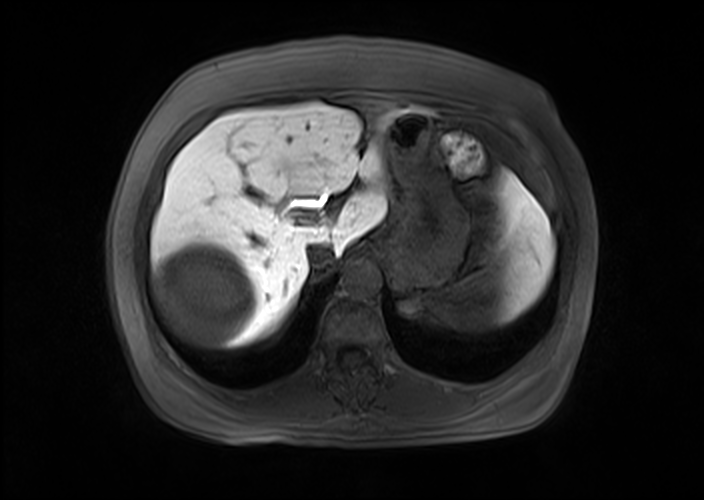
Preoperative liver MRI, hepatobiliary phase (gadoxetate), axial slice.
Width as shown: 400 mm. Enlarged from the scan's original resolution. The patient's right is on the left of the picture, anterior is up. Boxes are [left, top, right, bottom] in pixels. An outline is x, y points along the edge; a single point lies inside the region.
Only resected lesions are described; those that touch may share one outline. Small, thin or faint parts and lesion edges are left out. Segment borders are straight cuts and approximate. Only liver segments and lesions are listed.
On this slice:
- Segment I: (362, 213)
- Segment III: (371, 172) and (527, 236)
- Segment IV: (316, 145)
- Segment VII: (213, 288)
- Segment VIII: (229, 176)
- Hepatic lesion: [150, 242, 257, 349]; in segment VII; measuring 64 mm on this slice; darker than the surrounding parenchyma